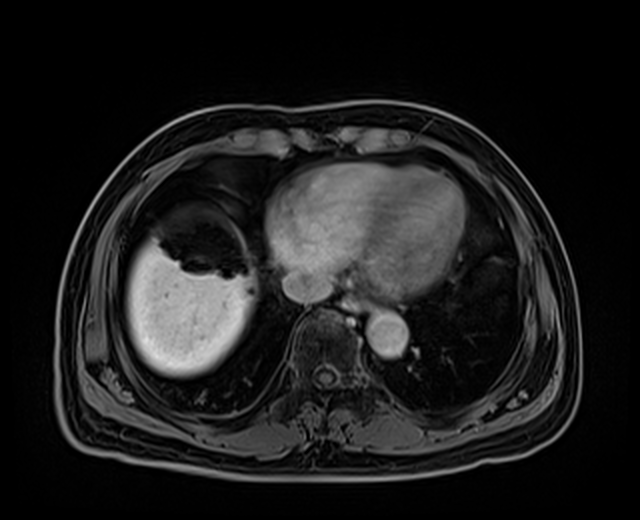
Liver MRI in the hepatobiliary phase after gadoxetic acid, transverse slice.
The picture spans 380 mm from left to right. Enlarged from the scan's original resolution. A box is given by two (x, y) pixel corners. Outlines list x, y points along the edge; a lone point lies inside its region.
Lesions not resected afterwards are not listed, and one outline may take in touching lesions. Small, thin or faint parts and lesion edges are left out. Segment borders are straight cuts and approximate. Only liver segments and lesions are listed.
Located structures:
- Segment VII (right posterior section, superior): (186, 336)
- Segment VIII (right anterior section, superior): (156, 279)
No resected lesion lies on this slice.